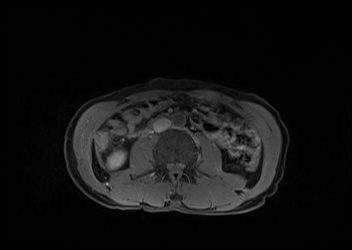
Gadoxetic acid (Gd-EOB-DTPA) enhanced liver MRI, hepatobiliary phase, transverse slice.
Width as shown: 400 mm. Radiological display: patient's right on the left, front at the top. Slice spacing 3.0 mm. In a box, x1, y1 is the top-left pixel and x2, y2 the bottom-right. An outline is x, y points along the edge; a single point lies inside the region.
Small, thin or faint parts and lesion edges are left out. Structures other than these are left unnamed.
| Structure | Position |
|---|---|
| right paraspinal muscle group (erector spinae) | outline 144,177 153,180 155,183 168,184 169,194 167,199 161,205 152,205 144,201 124,202 111,194 112,189 122,185 129,185 |
| left paraspinal muscle group (erector spinae) | outline 202,176 207,178 211,183 234,192 239,198 238,200 226,207 191,207 186,205 183,202 183,196 181,193 183,184 195,185 196,178 200,178 |